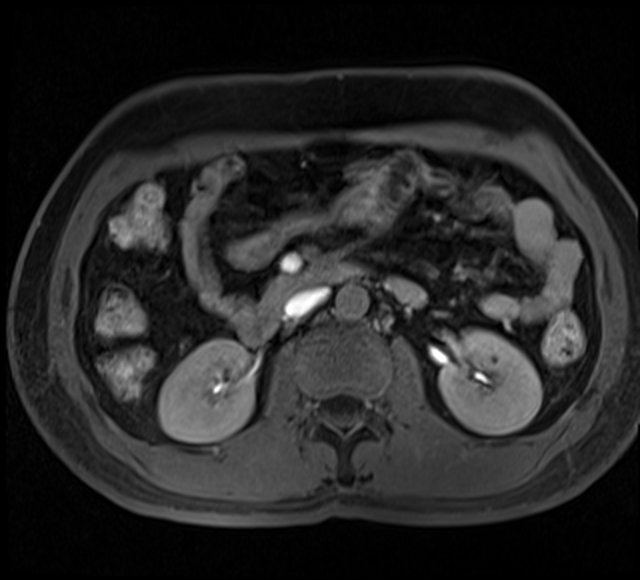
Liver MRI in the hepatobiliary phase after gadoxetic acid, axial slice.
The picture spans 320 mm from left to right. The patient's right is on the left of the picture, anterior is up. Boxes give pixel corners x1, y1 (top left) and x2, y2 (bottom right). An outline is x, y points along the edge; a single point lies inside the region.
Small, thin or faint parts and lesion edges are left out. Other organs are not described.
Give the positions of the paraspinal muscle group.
The right paraspinal muscle group occupies outline 274,430 293,430 306,440 325,444 337,454 337,471 324,477 321,487 299,497 242,501 188,491 158,477 148,465 148,456 154,452 217,460 259,442. The left paraspinal muscle group is seen at outline 400,428 474,452 525,446 537,448 541,457 525,477 487,497 386,497 375,489 368,491 366,482 374,476 360,477 354,465 356,446 391,438.